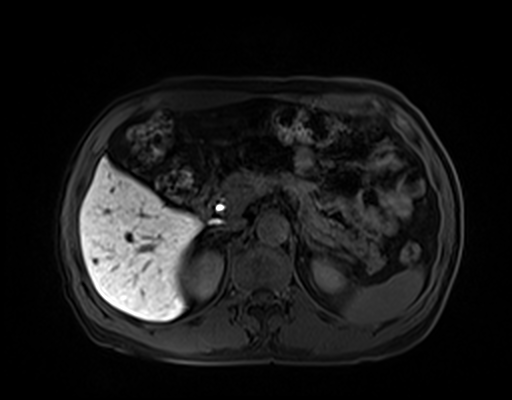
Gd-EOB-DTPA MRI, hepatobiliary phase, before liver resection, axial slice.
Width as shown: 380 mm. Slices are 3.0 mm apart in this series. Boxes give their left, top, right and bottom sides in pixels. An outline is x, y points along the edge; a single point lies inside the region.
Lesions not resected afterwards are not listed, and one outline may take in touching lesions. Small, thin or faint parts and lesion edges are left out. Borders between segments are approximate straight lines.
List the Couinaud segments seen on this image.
Segments V and VI.
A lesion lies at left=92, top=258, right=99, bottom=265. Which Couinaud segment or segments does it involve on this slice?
Segments V and VI.
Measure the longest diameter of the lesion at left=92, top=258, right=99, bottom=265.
About 6 mm.
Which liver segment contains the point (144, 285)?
Segment VI.
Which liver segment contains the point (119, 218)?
Segment V.
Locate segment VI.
Outline (180, 246) (185, 246) (185, 249) (179, 258) (175, 281) (183, 307) (175, 317) (163, 321) (142, 319) (112, 305) (100, 295) (86, 267) (86, 264) (94, 262).